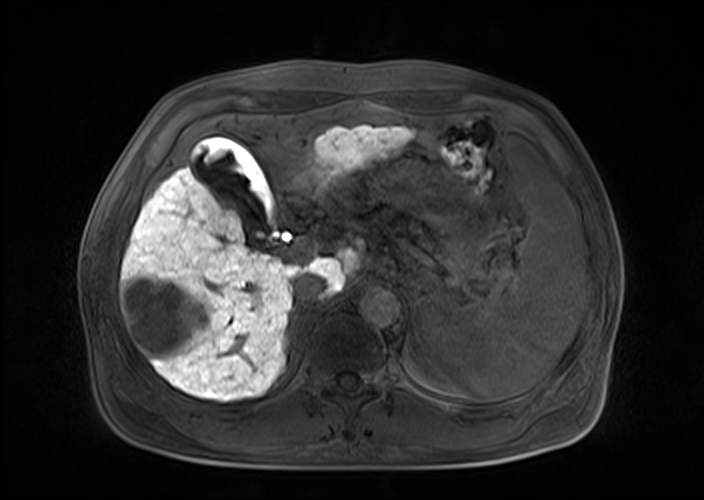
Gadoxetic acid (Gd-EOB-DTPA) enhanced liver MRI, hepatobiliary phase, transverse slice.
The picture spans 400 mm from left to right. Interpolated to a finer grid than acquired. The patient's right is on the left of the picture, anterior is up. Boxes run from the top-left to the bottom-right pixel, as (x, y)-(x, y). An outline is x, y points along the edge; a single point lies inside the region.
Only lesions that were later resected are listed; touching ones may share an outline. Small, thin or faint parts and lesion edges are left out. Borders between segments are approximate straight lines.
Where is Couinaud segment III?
Outline (332, 124) (344, 128) (355, 128) (360, 124) (369, 124) (372, 128) (403, 124) (415, 130) (415, 137) (387, 157) (374, 159) (363, 169) (328, 175) (326, 168) (316, 161) (318, 154) (314, 140).
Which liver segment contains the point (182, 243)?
Couinaud segment V.
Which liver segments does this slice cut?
Couinaud segments I, III, V and VI.
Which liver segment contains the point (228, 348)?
Couinaud segment VI.
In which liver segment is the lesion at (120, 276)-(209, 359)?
Couinaud segment VI with extension into Couinaud segment V.
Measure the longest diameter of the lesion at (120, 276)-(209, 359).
About 54 mm.
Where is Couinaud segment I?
Outline (344, 248) (353, 250) (357, 256) (357, 265) (347, 276) (343, 289) (328, 293) (326, 280) (321, 275) (306, 273) (304, 268) (314, 258) (335, 258).
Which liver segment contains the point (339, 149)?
Couinaud segment III.